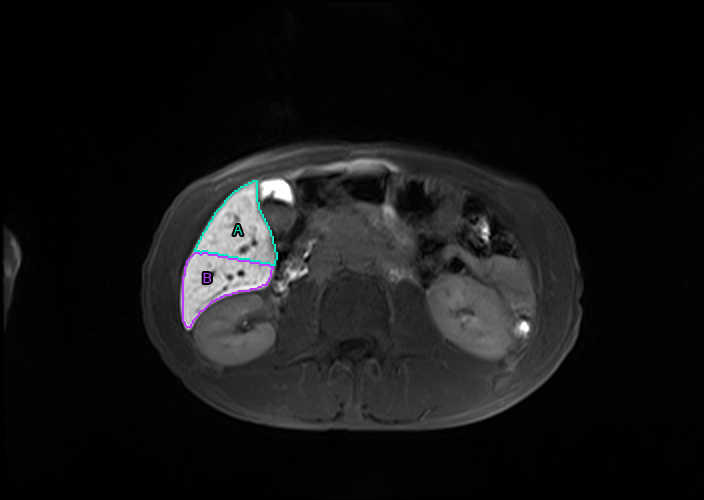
Preoperative liver MRI, hepatobiliary phase (gadoxetate), axial image, with lettered outlines.
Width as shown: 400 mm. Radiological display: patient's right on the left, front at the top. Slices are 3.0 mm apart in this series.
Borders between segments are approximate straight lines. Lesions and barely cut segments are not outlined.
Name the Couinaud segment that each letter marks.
A: segment V
B: segment VI